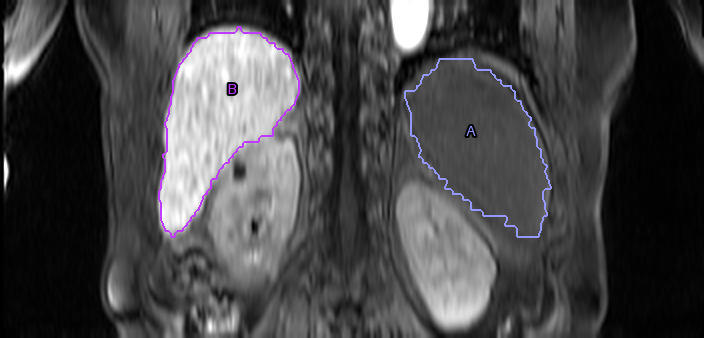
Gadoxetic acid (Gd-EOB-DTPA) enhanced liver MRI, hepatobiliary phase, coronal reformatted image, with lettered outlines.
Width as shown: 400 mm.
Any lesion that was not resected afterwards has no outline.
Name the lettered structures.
A: spleen
B: liver